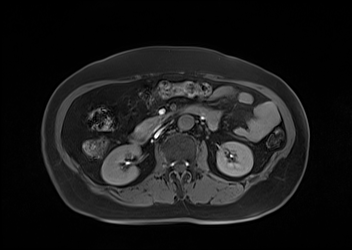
Gadoxetic acid (Gd-EOB-DTPA) enhanced liver MRI, hepatobiliary phase, transverse slice.
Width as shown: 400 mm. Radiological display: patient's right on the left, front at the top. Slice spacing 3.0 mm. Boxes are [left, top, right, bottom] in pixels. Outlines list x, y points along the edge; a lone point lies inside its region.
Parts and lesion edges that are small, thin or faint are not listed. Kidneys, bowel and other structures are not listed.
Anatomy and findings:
- Right back muscle group (paraspinal): outline 152,179 156,183 172,181 175,188 175,195 172,203 169,204 153,201 150,205 137,205 124,202 118,197 119,192 145,185
- Left back muscle group (paraspinal): outline 204,178 222,185 237,185 241,188 241,192 236,198 225,203 213,204 210,201 206,203 192,203 184,189 185,182 189,179 191,181 196,181